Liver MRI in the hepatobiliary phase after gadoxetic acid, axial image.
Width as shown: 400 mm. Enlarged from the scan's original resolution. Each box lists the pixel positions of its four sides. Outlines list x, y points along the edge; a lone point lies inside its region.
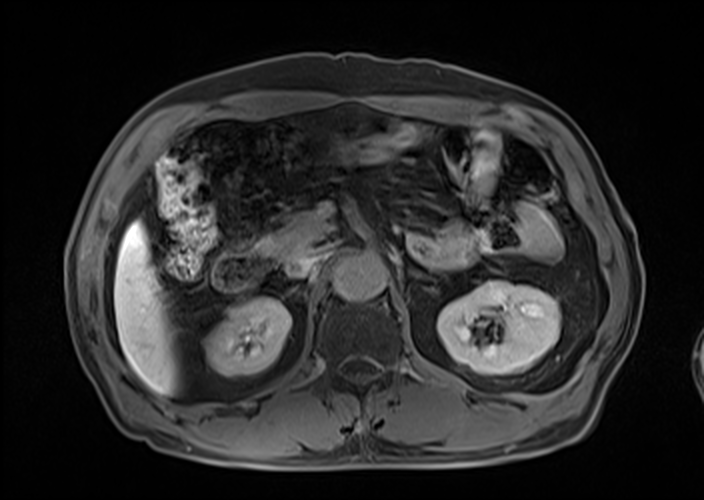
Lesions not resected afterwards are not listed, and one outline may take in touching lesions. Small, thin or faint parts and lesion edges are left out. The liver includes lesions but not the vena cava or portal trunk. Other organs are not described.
{"liver": "left=114, top=226, right=175, bottom=393", "right paraspinal muscle group (erector spinae)": "left=198, top=394, right=359, bottom=457", "left paraspinal muscle group (erector spinae)": "left=366, top=386, right=531, bottom=449"}
No resected lesion lies on this slice.